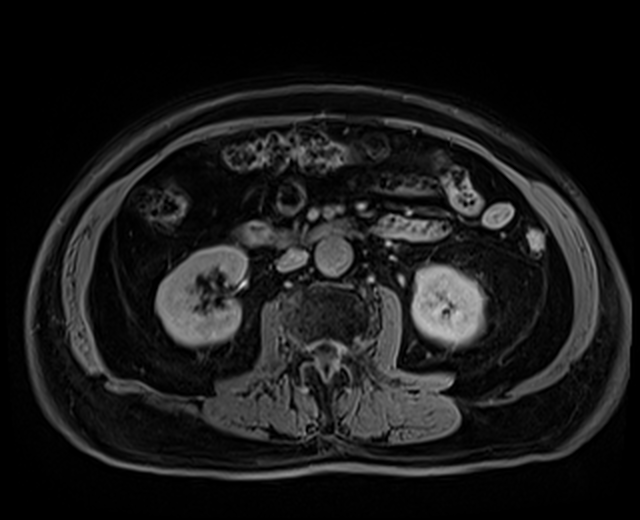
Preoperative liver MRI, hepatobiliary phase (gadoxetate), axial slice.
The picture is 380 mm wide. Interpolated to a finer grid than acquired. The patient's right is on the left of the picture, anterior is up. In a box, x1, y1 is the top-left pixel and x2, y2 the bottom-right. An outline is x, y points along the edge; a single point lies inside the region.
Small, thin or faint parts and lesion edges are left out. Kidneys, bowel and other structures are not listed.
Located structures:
- Right paraspinal muscle group (erector spinae): x1=202 y1=374 x2=317 y2=439
- Left paraspinal muscle group (erector spinae): x1=336 y1=384 x2=459 y2=445